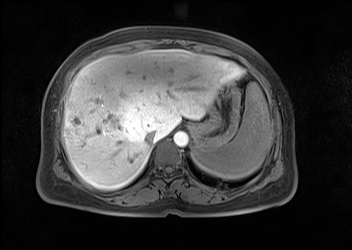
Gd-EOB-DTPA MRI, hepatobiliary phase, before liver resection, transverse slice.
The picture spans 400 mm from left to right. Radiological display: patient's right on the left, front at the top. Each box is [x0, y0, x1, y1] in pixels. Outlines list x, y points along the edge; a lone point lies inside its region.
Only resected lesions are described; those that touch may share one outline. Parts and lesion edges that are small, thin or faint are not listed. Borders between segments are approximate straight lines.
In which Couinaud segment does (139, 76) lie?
Couinaud segment IV.
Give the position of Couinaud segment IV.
Outline 144,49 163,49 166,110 164,109 156,113 149,122 91,63 101,55 126,53.
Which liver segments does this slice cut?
Couinaud segments I, II, IV, VII and VIII.
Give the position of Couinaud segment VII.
Outline 140,138 145,138 144,139 149,147 148,159 137,177 127,185 119,188 101,189 89,184 77,173 64,151 64,145 78,145.
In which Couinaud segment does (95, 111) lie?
Couinaud segment VIII.